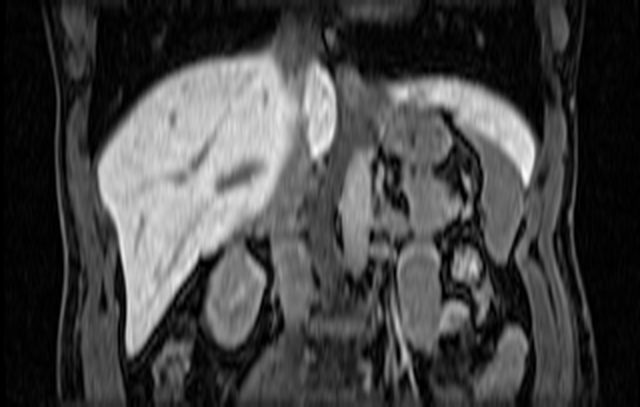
Preoperative liver MRI, hepatobiliary phase (gadoxetate), coronal reformat.
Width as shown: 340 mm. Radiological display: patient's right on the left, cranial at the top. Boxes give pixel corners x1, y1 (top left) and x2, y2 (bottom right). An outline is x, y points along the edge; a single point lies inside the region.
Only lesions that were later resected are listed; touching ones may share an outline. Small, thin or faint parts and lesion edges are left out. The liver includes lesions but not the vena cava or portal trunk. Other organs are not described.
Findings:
- Liver: outline 208,57 273,57 287,96 302,69 318,62 333,86 333,139 320,157 311,157 300,140 293,142 289,156 276,169 271,165 261,202 235,219 210,248 201,250 139,349 128,349 122,250 112,210 100,190 100,165 108,142 148,91 179,68 192,68 and outline 417,79 458,79 461,85 480,85 482,90 492,90 513,113 518,113 525,120 533,148 533,168 527,185 522,173 524,165 515,163 514,154 504,142 496,135 489,135 480,123 469,123 454,106 445,106 442,101 403,101 400,95 392,94 395,85 414,85
- Spleen: outline 461,124 472,124 475,130 488,136 495,147 513,159 517,171 517,207 521,213 515,221 517,230 511,238 504,265 496,264 486,241 484,159 478,151 478,142 464,134
No resected lesion lies on this slice.